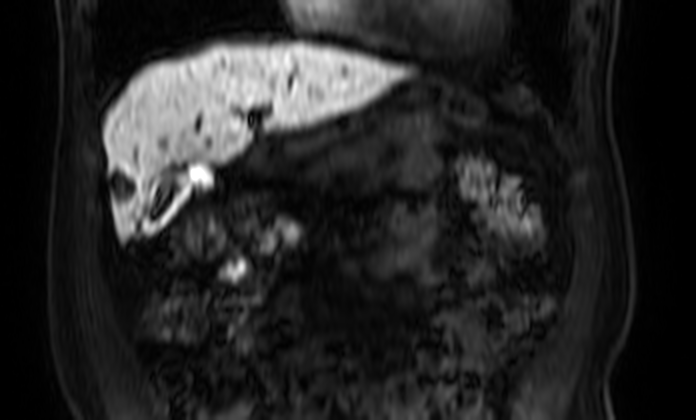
Liver MRI in the hepatobiliary phase after gadoxetic acid, coronal reconstruction from the axial series.
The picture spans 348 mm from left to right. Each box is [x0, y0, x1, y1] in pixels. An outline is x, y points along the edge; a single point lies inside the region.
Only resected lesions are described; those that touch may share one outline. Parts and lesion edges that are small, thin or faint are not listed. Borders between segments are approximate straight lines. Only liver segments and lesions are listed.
{"segment II (left lateral section, superior)": "outline 262,40 362,48 365,56 376,56 387,64 408,64 419,74 399,79 390,91 383,91 364,107 357,107 356,115 272,115 258,107 262,94", "segment III (left lateral section, inferior)": "outline 261,116 327,116 329,122 322,127 299,127 296,131 265,131", "segment IV (left medial section)": "outline 232,40 261,40 261,94 257,107 249,109 249,126 245,130 251,133 251,138 245,150 228,163 216,163 218,93 214,81 236,46", "segment V (right anterior section, inferior)": "outline 108,148 215,148 215,163 191,159 188,163 157,167 145,181 147,186 143,190 149,194 139,197 143,202 131,217 133,230 127,247 118,242 114,226 106,182", "segment VIII (right anterior section, superior)": "outline 213,40 231,40 235,45 213,81 217,93 215,147 107,147 102,142 100,133 108,122 110,109 124,102 120,93 139,72 169,56 202,52", "lesion": "outline 119,160 133,161 139,169 137,178 141,181 139,186 143,189 128,211 117,211 112,206 108,194 110,177 106,173 110,165 116,164; lying in segment V; longest diameter 27 mm here"}